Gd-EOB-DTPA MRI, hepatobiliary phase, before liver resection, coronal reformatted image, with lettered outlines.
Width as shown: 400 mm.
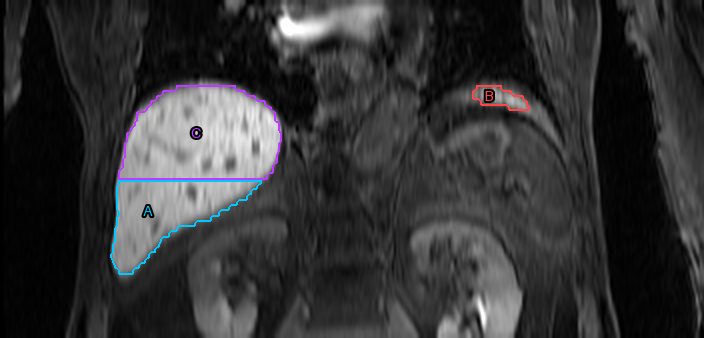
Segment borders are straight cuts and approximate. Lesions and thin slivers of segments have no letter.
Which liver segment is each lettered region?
A: S6
B: S2
C: S7